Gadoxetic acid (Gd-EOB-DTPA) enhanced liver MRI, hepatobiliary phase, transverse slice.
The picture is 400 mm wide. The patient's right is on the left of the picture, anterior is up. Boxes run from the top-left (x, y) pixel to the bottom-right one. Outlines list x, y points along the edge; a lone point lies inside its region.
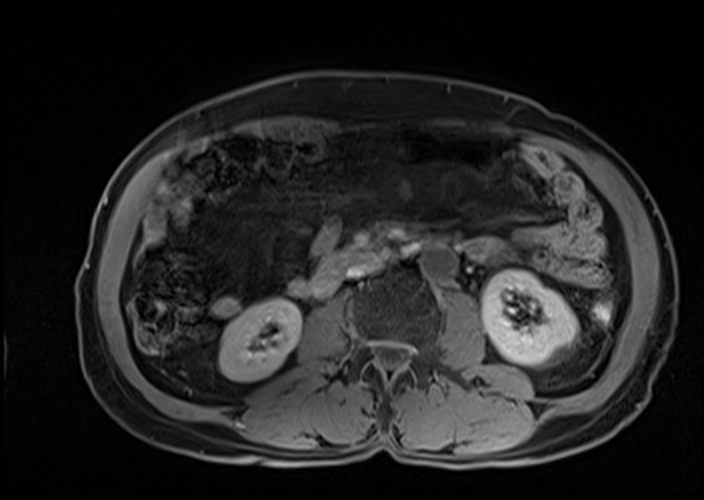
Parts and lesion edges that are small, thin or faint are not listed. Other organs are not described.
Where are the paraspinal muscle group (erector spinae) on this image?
The right paraspinal muscle group (erector spinae) occupies (238, 372) to (369, 449). The left paraspinal muscle group (erector spinae) lies at (392, 376) to (529, 453).